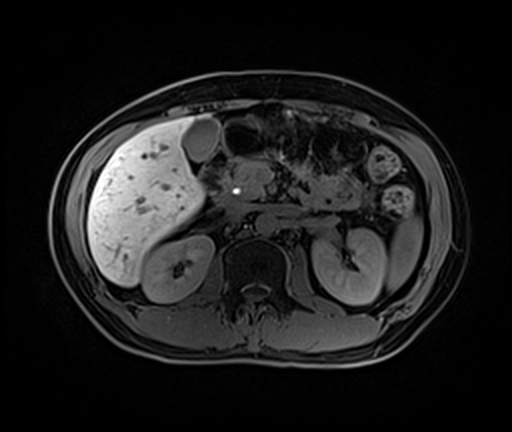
Liver MRI in the hepatobiliary phase after gadoxetic acid, axial slice.
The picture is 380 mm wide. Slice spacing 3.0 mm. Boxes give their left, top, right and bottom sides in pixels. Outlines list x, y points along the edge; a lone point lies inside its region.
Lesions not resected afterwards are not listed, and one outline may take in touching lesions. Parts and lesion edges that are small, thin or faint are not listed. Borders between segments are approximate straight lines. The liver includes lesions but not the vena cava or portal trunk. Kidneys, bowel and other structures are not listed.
The liver occupies outline (182, 118) (191, 118) (191, 123) (181, 136) (181, 149) (191, 175) (201, 186) (203, 199) (189, 217) (152, 243) (143, 254) (137, 283) (120, 285) (100, 271) (90, 249) (88, 210) (94, 188) (102, 170) (124, 142) (150, 126). Spleen: outline (410, 218) (415, 220) (419, 226) (419, 241) (417, 242) (415, 259) (401, 283) (392, 285) (390, 283) (390, 272) (392, 271) (394, 240) (400, 229) (400, 224). The right paraspinal musculature occupies outline (202, 306) (217, 306) (221, 315) (232, 322) (245, 320) (249, 324) (249, 333) (243, 338) (243, 343) (236, 343) (233, 347) (180, 347) (146, 333) (138, 321) (140, 314) (171, 316) (176, 312) (195, 310). Left paraspinal musculature: outline (294, 308) (318, 318) (369, 316) (375, 318) (377, 333) (361, 343) (333, 349) (268, 347) (258, 335) (260, 324) (266, 318) (285, 320).
No resected lesion lies on this slice.